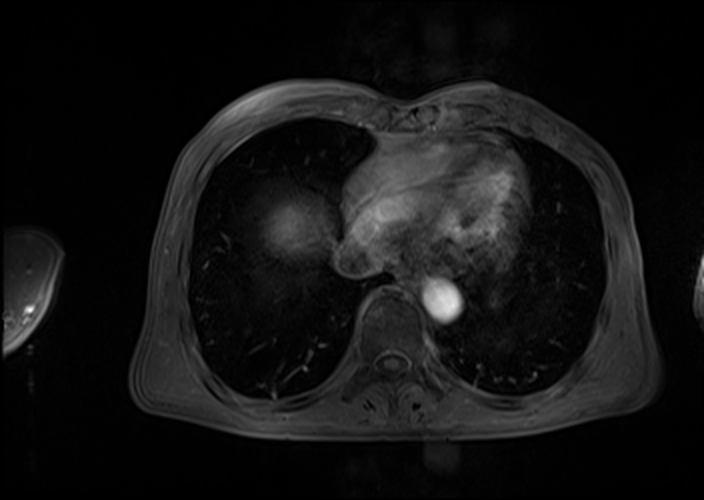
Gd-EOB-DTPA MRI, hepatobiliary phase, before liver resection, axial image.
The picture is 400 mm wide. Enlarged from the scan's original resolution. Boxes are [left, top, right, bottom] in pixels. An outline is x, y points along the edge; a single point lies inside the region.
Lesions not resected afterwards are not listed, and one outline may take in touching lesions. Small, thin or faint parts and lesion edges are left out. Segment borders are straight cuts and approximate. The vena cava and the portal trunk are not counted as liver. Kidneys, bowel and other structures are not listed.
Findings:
- Liver: (289, 231)
No lesion that was later resected is cut by this slice.